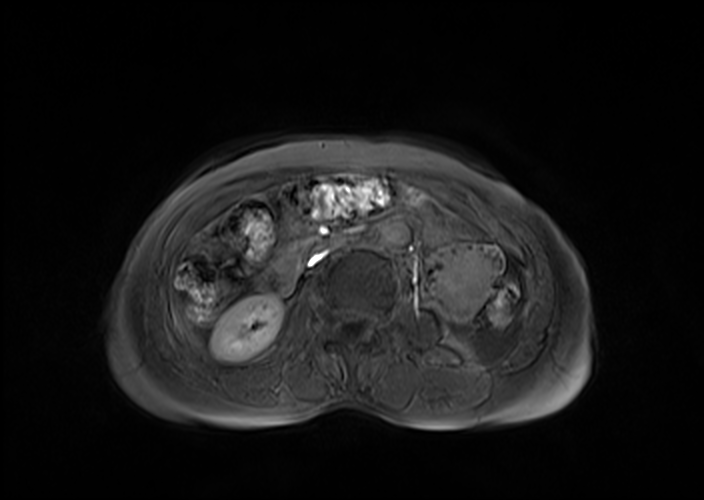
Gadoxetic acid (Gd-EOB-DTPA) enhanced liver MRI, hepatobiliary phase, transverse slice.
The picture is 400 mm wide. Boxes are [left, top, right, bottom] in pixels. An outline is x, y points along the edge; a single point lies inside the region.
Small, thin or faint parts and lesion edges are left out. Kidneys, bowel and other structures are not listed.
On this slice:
- Right paraspinal muscle group: (305, 377)
- Left paraspinal muscle group: outline 380,350 410,366 427,358 440,366 481,368 489,378 487,395 471,409 453,415 434,415 431,407 422,405 419,395 407,405 392,405 380,399 375,387 360,381 364,362